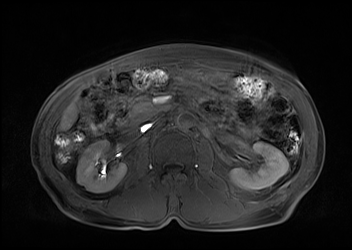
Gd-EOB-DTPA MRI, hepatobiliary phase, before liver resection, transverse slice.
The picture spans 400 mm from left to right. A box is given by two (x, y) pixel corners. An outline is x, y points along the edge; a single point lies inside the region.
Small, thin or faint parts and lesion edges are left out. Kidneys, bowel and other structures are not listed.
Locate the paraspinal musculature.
The right paraspinal musculature lies at outline (144, 182) (156, 189) (163, 183) (168, 185) (169, 191) (166, 196) (166, 209) (163, 216) (153, 220) (136, 220) (118, 217) (110, 212) (108, 206) (112, 200) (121, 197) (125, 193). Left paraspinal musculature: outline (182, 182) (191, 189) (200, 183) (204, 183) (212, 189) (223, 193) (228, 198) (239, 201) (243, 206) (243, 210) (234, 218) (217, 222) (189, 219) (182, 212) (181, 196) (178, 194) (178, 186).